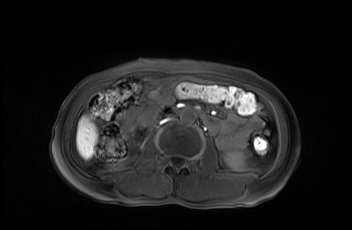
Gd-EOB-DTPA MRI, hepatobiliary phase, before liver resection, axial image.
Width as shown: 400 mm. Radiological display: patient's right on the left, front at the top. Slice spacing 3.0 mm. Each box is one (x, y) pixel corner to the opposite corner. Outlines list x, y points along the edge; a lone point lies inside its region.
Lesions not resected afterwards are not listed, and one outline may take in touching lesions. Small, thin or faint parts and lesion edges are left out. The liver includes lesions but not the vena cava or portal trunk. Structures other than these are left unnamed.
{"liver": "outline 82,116 87,116 96,129 96,139 92,154 89,158 82,157 77,149 78,122", "right paraspinal musculature": "(138, 184)", "left paraspinal musculature": "outline 182,176 234,180 243,184 244,192 238,197 190,199 184,197 179,190 179,181"}